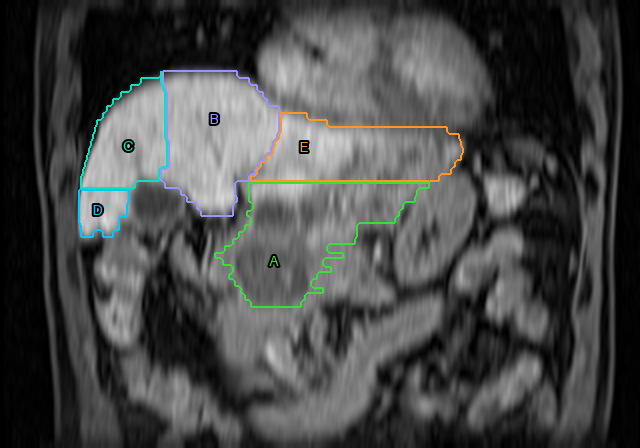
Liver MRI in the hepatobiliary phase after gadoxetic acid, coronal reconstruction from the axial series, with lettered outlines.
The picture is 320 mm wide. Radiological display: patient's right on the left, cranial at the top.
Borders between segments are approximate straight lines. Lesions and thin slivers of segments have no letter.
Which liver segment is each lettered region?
A: Couinaud segment III
B: Couinaud segment IV
C: Couinaud segment VIII
D: Couinaud segment V
E: Couinaud segment II